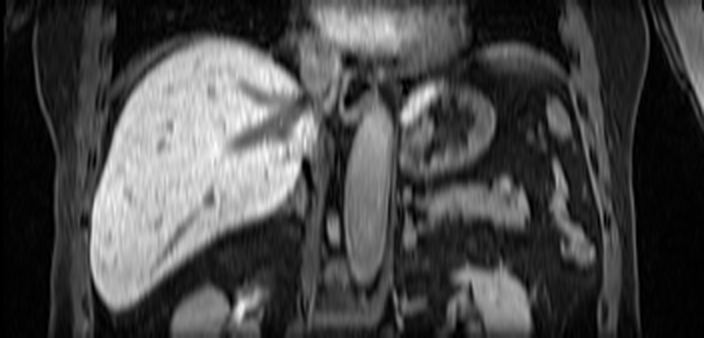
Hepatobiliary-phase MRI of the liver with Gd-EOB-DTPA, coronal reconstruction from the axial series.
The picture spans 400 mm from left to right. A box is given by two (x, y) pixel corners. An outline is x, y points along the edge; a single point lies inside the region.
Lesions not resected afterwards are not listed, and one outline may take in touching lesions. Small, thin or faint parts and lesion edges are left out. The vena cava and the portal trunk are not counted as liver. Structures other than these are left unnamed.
The liver occupies box (88, 37)-(317, 311) and outline (422, 85) (445, 85) (445, 88) (433, 96) (424, 110) (417, 112) (417, 120) (402, 120) (404, 101) (408, 100) (415, 90) (420, 90). The spleen lies at (546, 100)-(569, 136).
No resected lesion lies on this slice.